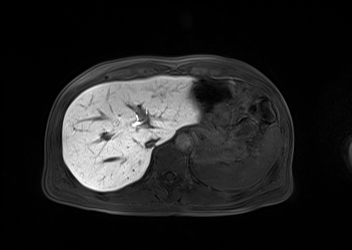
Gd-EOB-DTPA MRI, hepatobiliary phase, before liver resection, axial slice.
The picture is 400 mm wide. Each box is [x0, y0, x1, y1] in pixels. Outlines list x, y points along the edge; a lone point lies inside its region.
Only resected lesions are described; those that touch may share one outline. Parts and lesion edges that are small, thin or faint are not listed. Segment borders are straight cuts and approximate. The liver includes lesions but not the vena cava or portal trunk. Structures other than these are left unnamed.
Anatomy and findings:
- Liver: outline 154,76 194,77 194,80 188,87 187,95 199,111 198,121 176,129 175,133 169,139 160,144 156,145 160,137 150,137 146,140 146,148 152,150 148,165 138,180 105,191 86,186 72,173 62,154 62,125 69,104 80,93 98,84 130,80 142,81
- Spleen: outline 272,126 276,126 279,130 279,145 267,172 254,183 244,187 223,187 202,175 204,168 242,164 254,158 260,151 266,130
No lesion that was later resected is cut by this slice.